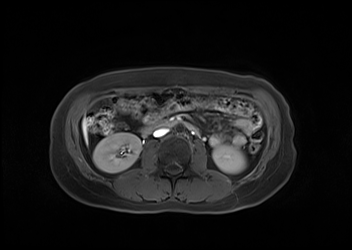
Preoperative liver MRI, hepatobiliary phase (gadoxetate), axial slice.
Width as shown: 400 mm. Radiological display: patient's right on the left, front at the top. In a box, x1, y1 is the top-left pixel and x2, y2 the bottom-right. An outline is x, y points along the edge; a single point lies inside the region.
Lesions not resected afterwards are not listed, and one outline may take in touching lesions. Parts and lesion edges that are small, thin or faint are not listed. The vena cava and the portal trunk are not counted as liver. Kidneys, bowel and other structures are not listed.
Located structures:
- Liver: (83, 123)
- Right paraspinal musculature: x1=114 y1=177 x2=170 y2=200
- Left paraspinal musculature: x1=175 y1=178 x2=230 y2=201